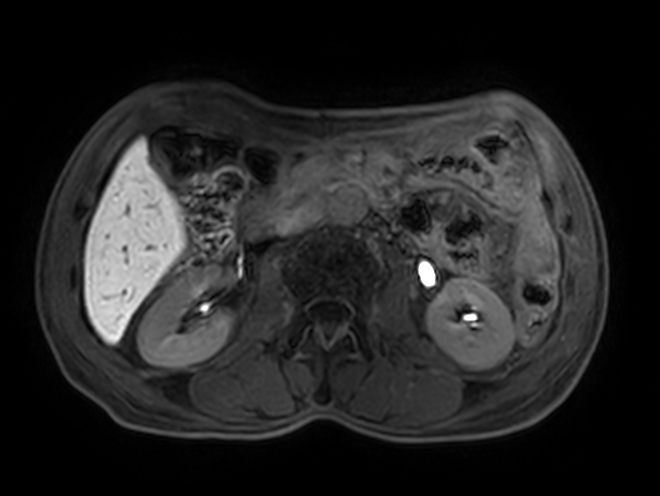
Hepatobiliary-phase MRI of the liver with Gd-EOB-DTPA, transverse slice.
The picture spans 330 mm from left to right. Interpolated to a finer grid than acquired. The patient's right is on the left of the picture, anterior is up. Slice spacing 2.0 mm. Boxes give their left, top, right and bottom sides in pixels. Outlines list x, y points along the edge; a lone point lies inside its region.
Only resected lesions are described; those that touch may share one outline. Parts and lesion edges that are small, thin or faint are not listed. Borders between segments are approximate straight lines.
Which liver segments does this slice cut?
Couinaud segments V and VI.
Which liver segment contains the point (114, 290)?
Couinaud segment VI.
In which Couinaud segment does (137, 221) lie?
Couinaud segment V.
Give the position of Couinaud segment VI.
Outline (150, 260) (171, 263) (133, 310) (119, 339) (104, 339) (92, 323) (86, 305) (86, 264).
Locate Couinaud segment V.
Outline (140, 140) (147, 148) (149, 167) (175, 204) (181, 247) (173, 259) (86, 263) (90, 228) (104, 192) (126, 152).